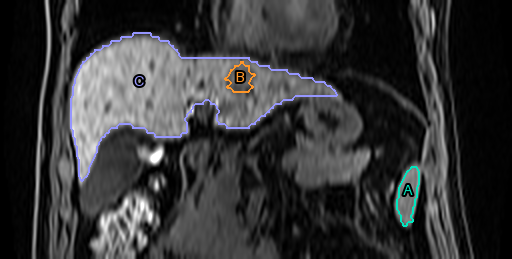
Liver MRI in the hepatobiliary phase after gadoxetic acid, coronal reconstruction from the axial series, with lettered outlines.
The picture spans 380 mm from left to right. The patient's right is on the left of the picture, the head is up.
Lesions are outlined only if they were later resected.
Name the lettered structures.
A: spleen
B: hepatic lesion (later resected)
C: liver